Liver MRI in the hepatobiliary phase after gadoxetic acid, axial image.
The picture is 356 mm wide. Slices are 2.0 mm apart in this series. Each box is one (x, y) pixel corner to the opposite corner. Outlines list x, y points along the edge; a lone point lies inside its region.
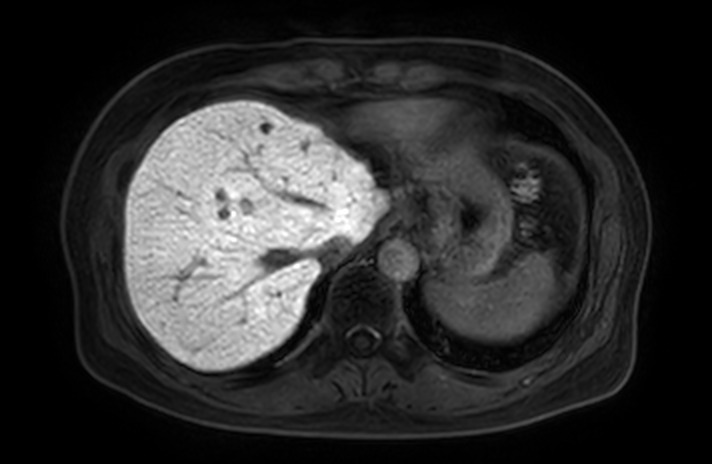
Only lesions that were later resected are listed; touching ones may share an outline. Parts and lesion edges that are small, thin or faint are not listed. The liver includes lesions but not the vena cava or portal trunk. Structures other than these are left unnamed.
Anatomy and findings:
- Liver: (124, 100) to (385, 369)
- Spleen: (430, 252) to (555, 335)
No resected lesion lies on this slice.